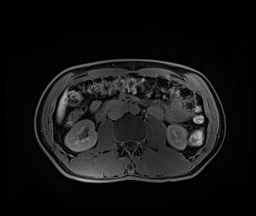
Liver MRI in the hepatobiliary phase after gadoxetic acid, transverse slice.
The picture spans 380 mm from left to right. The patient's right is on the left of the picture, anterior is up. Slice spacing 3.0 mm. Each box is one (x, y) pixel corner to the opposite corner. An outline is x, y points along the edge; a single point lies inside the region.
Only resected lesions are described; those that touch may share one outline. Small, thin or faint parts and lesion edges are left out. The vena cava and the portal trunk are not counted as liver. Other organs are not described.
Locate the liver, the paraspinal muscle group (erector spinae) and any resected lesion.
The liver lies at outline 65,93 66,93 66,95 65,96 65,98 64,99 64,101 65,102 64,103 64,106 63,107 63,110 62,111 62,113 60,115 58,113 58,107 59,106 60,101 61,100 61,99 62,98 63,95. The right paraspinal muscle group (erector spinae) is seen at (71, 151) to (129, 176). Left paraspinal muscle group (erector spinae): (133, 151) to (190, 177).
No lesion that was later resected is cut by this slice.